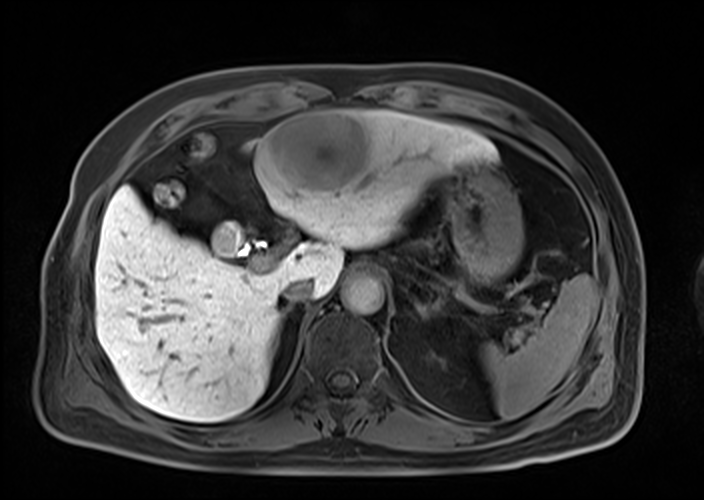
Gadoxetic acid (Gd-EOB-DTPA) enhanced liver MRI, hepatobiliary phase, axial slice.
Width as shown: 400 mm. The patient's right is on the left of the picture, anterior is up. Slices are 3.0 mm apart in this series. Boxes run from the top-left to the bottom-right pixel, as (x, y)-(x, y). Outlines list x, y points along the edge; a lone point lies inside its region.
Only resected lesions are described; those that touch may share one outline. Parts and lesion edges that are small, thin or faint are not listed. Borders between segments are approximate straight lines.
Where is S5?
Outline (120, 186) (133, 188) (141, 209) (149, 214) (154, 224) (163, 222) (172, 234) (199, 242) (214, 260) (232, 268) (243, 268) (242, 272) (271, 274) (281, 292) (275, 296) (275, 307) (94, 319) (94, 264) (100, 230) (106, 206).
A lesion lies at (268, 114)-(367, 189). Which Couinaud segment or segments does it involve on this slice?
S3.
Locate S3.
Outline (336, 108) (391, 108) (394, 112) (435, 118) (477, 130) (495, 144) (499, 159) (436, 181) (405, 212) (401, 231) (388, 237) (379, 247) (352, 249) (318, 239) (270, 205) (254, 171) (254, 154) (258, 142) (278, 124) (304, 112).
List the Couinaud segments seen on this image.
S1, S3, S5 and S6.
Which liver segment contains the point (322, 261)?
S1.
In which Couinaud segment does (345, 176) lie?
S3.
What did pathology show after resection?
Hepatocellular carcinoma.